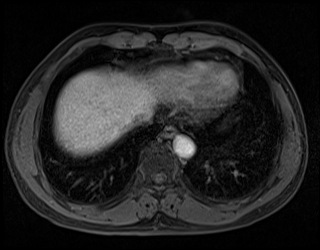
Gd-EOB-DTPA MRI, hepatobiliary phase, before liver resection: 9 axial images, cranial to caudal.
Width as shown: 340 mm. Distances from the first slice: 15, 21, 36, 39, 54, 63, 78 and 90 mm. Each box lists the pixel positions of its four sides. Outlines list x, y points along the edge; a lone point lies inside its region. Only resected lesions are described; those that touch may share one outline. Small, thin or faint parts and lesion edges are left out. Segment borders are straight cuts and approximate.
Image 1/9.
Seen here: S4, S7 and S8.
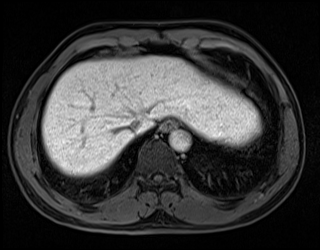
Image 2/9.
Seen here: S1, S2, S4, S7 and S8.
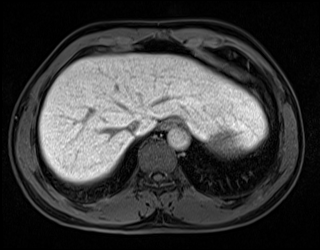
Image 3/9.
Seen here: S1, S2, S4, S7 and S8.
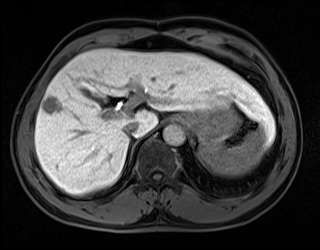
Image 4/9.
Seen here: S1, S2, S4, S7 and S8. Hepatic lesion at left=41, top=95, right=65, bottom=116, in S8, 27 mm across on this slice, hypointense to the surrounding liver.
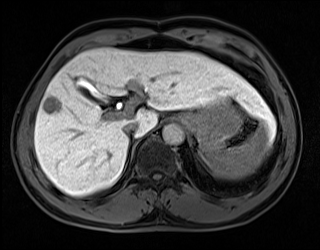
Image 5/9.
Seen here: S1, S3, S4, S7 and S8. Hepatic lesion at left=42, top=95, right=62, bottom=114, located in S8, 23 mm across on this slice, hypointense to the surrounding liver.
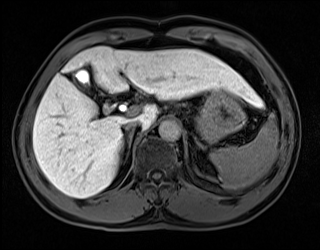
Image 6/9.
Seen here: S1, S3, S4, S5 and S6.
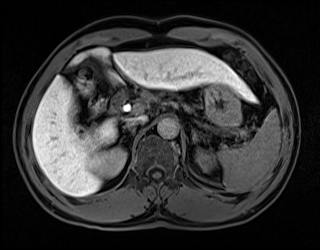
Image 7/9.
Seen here: S3, S4, S5 and S6.
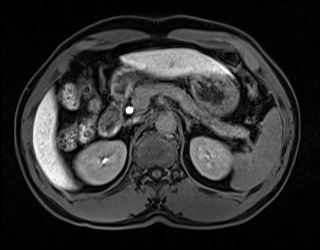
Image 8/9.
Seen here: S3, S5 and S6.
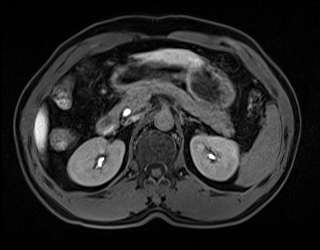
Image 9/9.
Seen here: the liver.
Overall: hepatic lesion in S8, up to 31 mm across; later resected. Pathology after resection: hepatocellular carcinoma with intrahepatic cholangiocarcinoma. Pathology of the surrounding liver: fibrosis or cirrhosis.